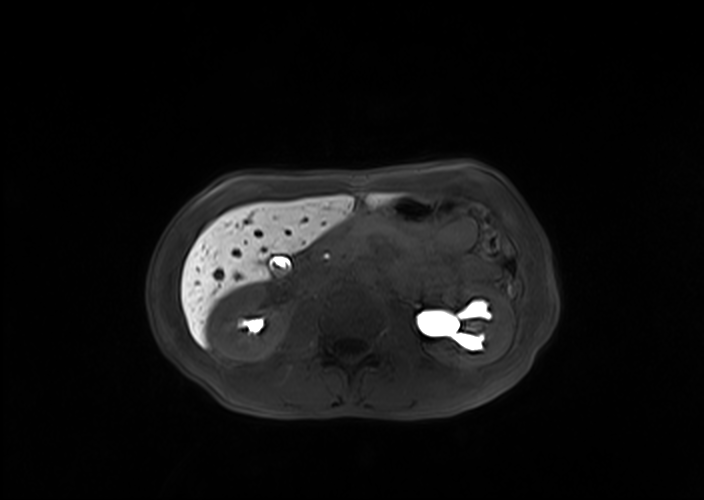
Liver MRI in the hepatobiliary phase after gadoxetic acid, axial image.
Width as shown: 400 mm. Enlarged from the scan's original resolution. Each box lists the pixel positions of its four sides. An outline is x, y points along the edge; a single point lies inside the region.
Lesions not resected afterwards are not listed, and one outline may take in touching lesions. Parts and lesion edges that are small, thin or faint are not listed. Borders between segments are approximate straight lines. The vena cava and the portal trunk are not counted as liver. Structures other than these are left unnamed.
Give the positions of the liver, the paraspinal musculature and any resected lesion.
The liver is seen at outline (336, 194) (349, 194) (355, 198) (351, 215) (309, 247) (297, 253) (272, 255) (267, 262) (267, 277) (248, 281) (224, 293) (207, 312) (203, 326) (207, 345) (200, 347) (184, 313) (180, 274) (188, 263) (192, 246) (206, 226) (246, 204) (287, 204) (308, 196) and outline (370, 192) (397, 192) (399, 197) (388, 199) (377, 207) (368, 207) (366, 205) (366, 196). The right paraspinal musculature is seen at (298, 386). Left paraspinal musculature: outline (394, 360) (411, 366) (416, 372) (479, 372) (481, 379) (473, 391) (439, 405) (418, 407) (420, 402) (416, 401) (403, 407) (376, 407) (366, 403) (358, 395) (358, 380) (384, 366) (391, 366).
This slice passes through no resected lesion.